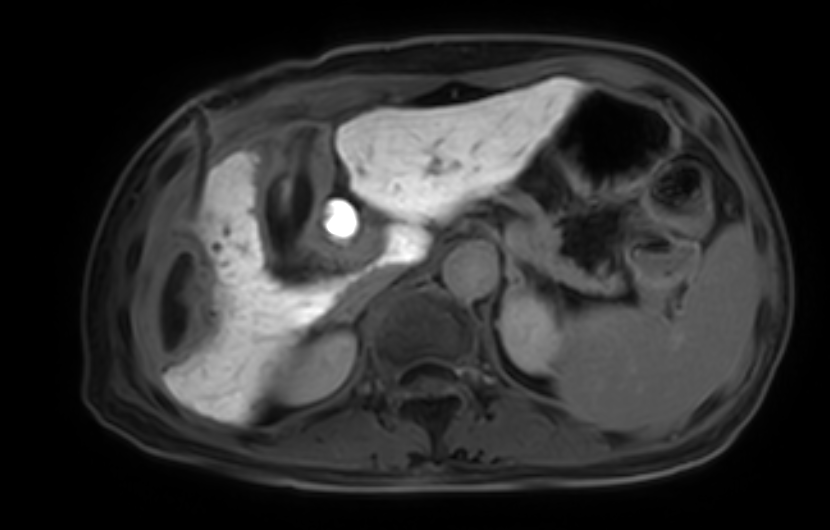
Gd-EOB-DTPA MRI, hepatobiliary phase, before liver resection, axial slice.
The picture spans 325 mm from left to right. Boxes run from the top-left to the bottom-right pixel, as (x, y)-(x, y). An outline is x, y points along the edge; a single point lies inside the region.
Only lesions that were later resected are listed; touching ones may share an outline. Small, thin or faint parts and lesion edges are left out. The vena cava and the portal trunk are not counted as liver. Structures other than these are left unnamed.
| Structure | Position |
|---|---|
| liver | outline (237, 154) (245, 155) (252, 165) (251, 212) (263, 271) (282, 289) (322, 289) (331, 293) (331, 300) (293, 332) (247, 414) (239, 420) (223, 420) (198, 411) (171, 391) (166, 375) (172, 368) (159, 366) (154, 357) (154, 328) (161, 269) (171, 244) (184, 233) (195, 232) (216, 257) (203, 235) (205, 184) (215, 167) and outline (557, 78) (576, 82) (578, 92) (519, 169) (489, 190) (468, 195) (420, 222) (428, 240) (421, 258) (411, 263) (385, 262) (390, 230) (400, 221) (354, 188) (337, 148) (339, 129) (378, 109) (460, 105) |
| spleen | (560, 225)-(754, 425) |
| right paraspinal muscle group | (260, 414)-(431, 467) |
| left paraspinal muscle group | (439, 402)-(601, 463) |
| focal liver lesion | (154, 232)-(220, 368); 55 mm across on this slice; hypointense to the surrounding liver |